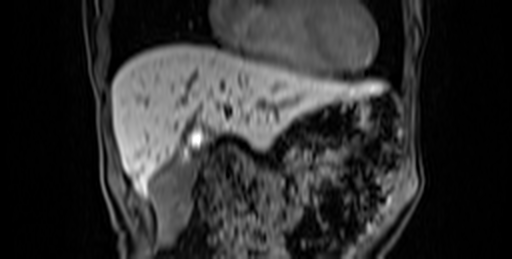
Hepatobiliary-phase MRI of the liver with Gd-EOB-DTPA, coronal reformat.
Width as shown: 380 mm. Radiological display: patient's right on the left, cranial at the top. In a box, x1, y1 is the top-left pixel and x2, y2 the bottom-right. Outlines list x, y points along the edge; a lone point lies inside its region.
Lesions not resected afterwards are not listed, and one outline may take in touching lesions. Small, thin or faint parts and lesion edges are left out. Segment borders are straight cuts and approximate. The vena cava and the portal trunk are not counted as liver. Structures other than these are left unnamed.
{"liver": "outline 172,45 219,49 243,61 263,61 307,77 347,85 378,81 381,87 366,96 337,96 327,104 299,112 266,149 257,149 230,128 208,128 192,117 171,156 149,175 145,193 140,193 124,168 116,140 112,86 122,65 132,57"}
No lesion that was later resected is cut by this slice.